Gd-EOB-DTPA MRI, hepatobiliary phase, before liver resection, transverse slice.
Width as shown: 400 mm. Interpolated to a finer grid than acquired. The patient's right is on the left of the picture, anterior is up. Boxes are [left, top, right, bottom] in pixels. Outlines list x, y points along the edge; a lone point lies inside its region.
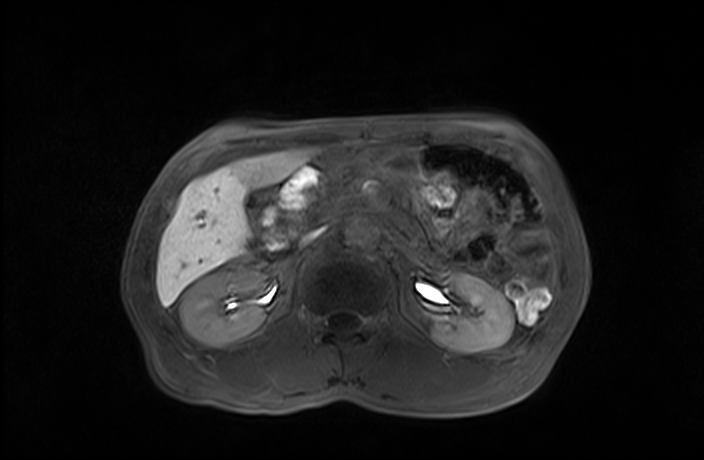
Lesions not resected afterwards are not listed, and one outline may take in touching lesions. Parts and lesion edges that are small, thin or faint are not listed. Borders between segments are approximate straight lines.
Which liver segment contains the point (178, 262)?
Segment VI (right posterior section, inferior).
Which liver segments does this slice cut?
Segments IV, V and VI.